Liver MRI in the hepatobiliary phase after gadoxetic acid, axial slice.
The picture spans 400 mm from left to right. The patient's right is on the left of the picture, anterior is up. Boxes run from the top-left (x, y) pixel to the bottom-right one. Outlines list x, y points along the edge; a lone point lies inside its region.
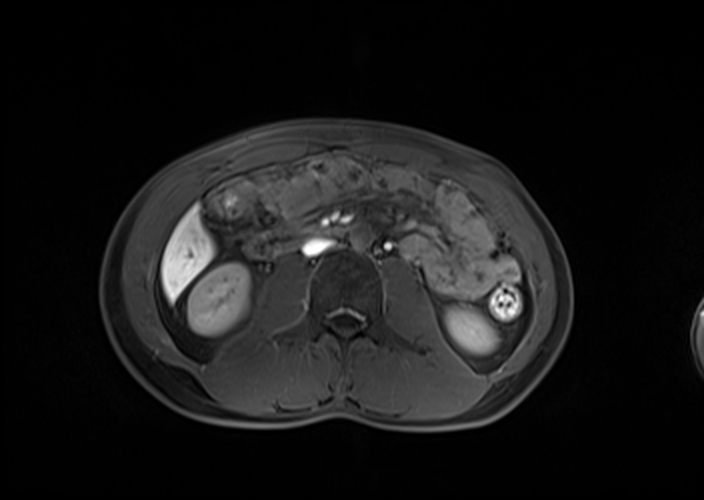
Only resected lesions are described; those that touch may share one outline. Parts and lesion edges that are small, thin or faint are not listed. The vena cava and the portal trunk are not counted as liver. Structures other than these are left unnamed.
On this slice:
- Liver: outline 194,202 199,202 201,221 211,238 215,255 195,277 187,280 189,283 170,303 162,287 162,256 174,230
- Right back muscle group (paraspinal): outline 272,344 287,344 290,348 295,344 306,356 327,356 333,368 329,395 320,397 315,405 248,407 224,399 210,385 210,366 228,358 257,354
- Left back muscle group (paraspinal): outline 390,350 407,352 430,368 467,374 477,380 477,391 467,403 437,413 410,415 366,409 352,395 354,360 358,356 385,360
This slice passes through no resected lesion.